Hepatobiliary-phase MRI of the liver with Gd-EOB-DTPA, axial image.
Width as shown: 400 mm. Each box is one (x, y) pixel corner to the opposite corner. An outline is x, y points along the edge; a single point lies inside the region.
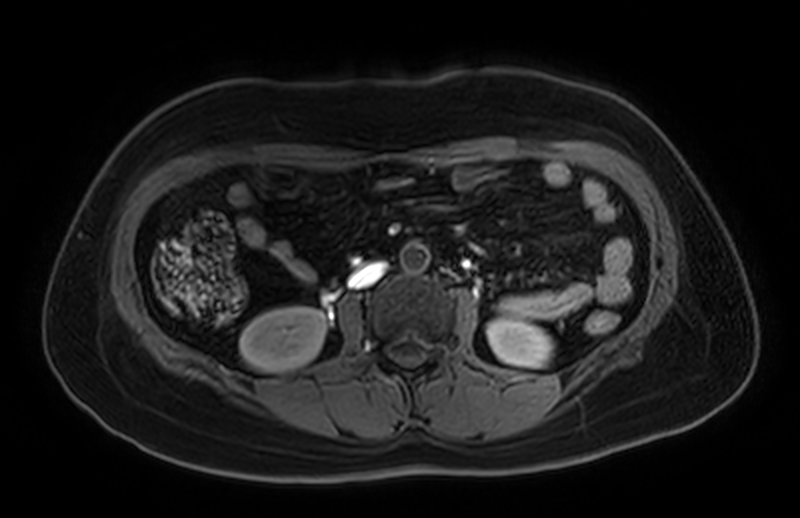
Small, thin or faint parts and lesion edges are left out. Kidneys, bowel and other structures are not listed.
{"right paraspinal muscle group": "(254, 380) to (405, 437)", "left paraspinal muscle group": "(418, 370) to (559, 439)"}